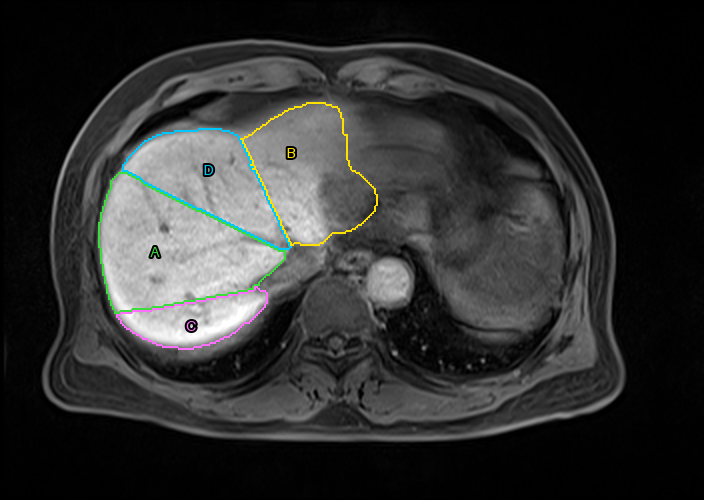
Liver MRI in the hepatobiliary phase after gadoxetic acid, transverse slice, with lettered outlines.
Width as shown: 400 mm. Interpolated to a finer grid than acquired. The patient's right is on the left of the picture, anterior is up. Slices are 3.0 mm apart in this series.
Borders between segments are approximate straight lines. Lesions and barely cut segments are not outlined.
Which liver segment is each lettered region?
A: segment 8
B: segment 2
C: segment 7
D: segment 4